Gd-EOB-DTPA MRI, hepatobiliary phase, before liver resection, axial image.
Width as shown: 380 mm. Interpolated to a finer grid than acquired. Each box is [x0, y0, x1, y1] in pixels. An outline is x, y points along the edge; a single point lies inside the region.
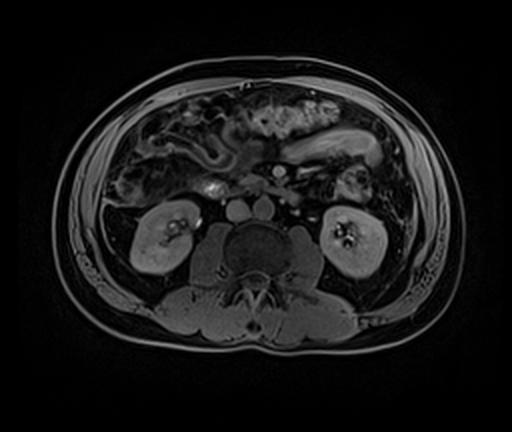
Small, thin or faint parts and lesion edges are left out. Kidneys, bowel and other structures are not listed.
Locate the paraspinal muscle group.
The right paraspinal muscle group occupies [160, 290, 251, 339]. Left paraspinal muscle group: [262, 302, 357, 343].